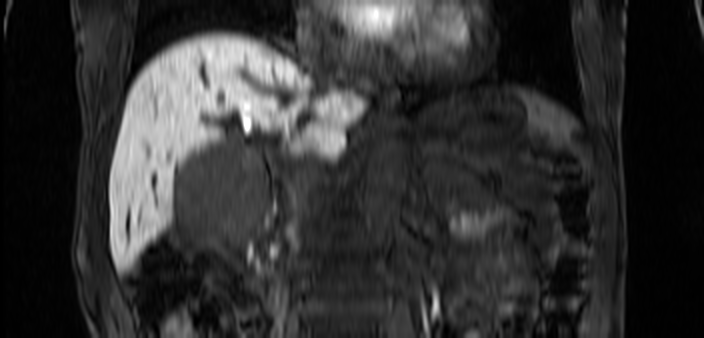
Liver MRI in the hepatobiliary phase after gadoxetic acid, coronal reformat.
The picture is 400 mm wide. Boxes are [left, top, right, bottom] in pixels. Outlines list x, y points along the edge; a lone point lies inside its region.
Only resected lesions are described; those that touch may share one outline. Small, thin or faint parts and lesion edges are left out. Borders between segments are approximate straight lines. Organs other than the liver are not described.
Segment I is seen at [294, 117, 347, 163]. Segment II is seen at [314, 90, 369, 126]. Segment IV: outline 298,74 309,75 311,93 319,95 319,104 316,105 316,101 311,99 305,109 299,112 292,126 279,126 282,107 286,104 288,85. Segment V: [108, 142, 269, 274]. Segment VIII is seen at [118, 26, 297, 142]. The focal liver lesion is seen at [170, 143, 269, 237], in segment V, 62 mm across on this slice, hypointense relative to the liver.